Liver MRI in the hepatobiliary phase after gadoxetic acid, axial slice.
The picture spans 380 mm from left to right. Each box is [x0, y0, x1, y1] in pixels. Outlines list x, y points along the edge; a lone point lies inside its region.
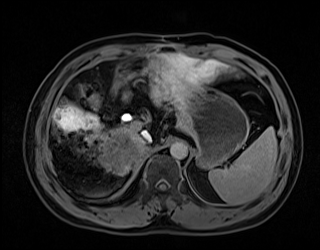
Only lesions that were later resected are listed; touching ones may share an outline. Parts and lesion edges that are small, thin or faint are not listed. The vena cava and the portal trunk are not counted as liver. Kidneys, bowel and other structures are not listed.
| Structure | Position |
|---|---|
| liver | outline 66,105 73,106 84,113 94,116 97,119 97,128 79,127 75,129 66,129 62,127 56,121 54,114 57,110 and outline 144,130 145,130 150,135 150,137 151,138 151,140 150,141 149,141 148,140 147,140 143,136 143,135 142,134 142,133 141,132 142,131 143,131 and outline 163,54 179,54 201,62 213,60 222,64 226,64 227,66 220,70 212,80 203,83 182,100 164,98 159,101 155,101 152,97 152,91 154,89 158,76 158,57 |
| spleen | outline 268,129 272,130 272,135 275,139 274,163 268,180 253,198 245,201 227,201 212,186 209,173 213,169 227,169 230,166 232,166 236,160 241,157 |
| lesion | outline 118,126 133,129 151,148 151,151 137,169 134,172 131,169 126,175 119,175 111,171 107,172 100,166 96,157 97,142 100,136 107,130; measuring 67 mm on this slice; darker than the surrounding parenchyma |